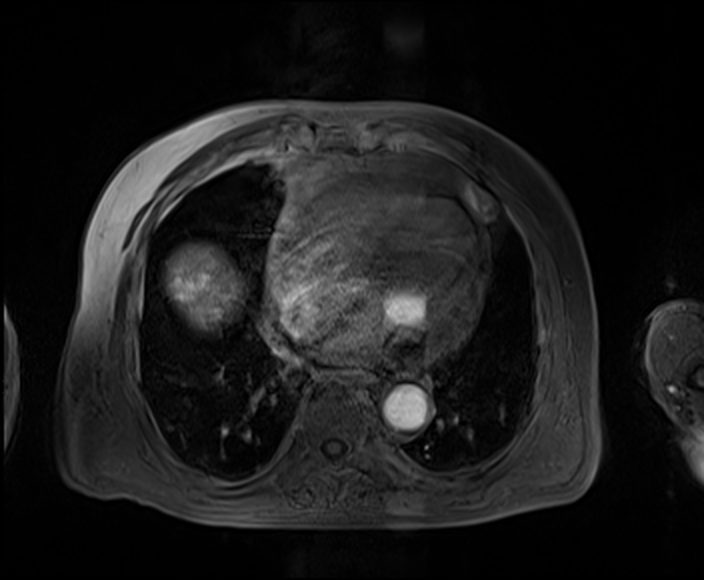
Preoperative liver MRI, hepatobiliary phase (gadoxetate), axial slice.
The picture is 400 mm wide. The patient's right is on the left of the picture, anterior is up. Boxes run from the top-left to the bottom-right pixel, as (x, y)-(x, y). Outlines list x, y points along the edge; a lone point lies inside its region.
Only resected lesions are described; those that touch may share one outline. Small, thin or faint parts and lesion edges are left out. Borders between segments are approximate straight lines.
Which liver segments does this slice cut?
S8.
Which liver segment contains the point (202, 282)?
S8.
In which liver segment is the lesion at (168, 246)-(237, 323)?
S8.
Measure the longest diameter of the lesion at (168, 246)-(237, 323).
About 46 mm.